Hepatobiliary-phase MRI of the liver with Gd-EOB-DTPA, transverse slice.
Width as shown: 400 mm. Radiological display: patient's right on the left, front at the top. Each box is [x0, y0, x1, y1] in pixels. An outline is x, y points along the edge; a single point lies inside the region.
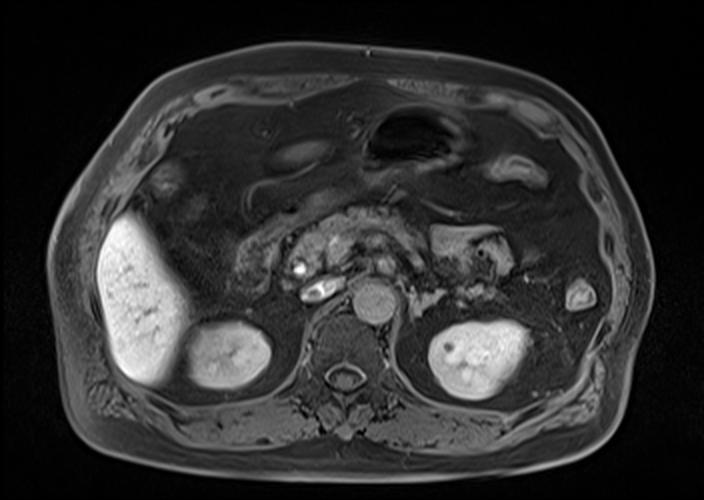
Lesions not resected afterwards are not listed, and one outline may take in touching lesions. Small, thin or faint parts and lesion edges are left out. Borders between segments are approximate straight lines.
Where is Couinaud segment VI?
Outline 102,300 189,302 189,323 163,383 153,387 142,385 116,365 102,319.
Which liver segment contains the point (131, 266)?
Couinaud segment V.
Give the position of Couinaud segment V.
Outline 126,206 137,214 153,236 187,299 100,299 96,279 100,248 112,222.
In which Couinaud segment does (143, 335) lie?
Couinaud segment VI.
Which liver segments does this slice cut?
Couinaud segments V and VI.